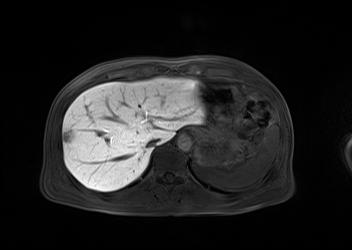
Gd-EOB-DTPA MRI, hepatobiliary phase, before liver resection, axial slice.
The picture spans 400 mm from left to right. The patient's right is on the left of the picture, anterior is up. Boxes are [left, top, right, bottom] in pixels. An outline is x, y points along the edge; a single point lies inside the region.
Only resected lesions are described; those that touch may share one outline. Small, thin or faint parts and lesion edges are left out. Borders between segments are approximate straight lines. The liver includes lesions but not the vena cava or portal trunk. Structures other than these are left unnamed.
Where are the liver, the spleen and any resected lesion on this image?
The liver is seen at outline 156,78 196,80 197,96 204,107 202,124 186,124 178,129 167,129 175,134 159,145 156,145 156,142 160,138 149,139 145,145 154,148 145,169 132,182 106,191 86,186 66,167 63,159 62,122 67,108 82,93 98,85. Spleen: outline 270,126 276,126 277,129 275,153 268,167 254,181 238,187 228,187 227,185 215,183 204,175 203,172 206,169 227,174 239,166 246,164 259,152 262,140. The lesion lies at outline 67,130 68,131 68,133 70,136 70,137 68,140 68,142 65,141 62,137 63,133, in S8, 14 mm across on this slice, darker than the surrounding parenchyma.